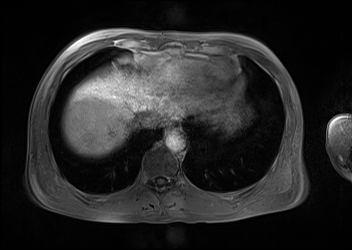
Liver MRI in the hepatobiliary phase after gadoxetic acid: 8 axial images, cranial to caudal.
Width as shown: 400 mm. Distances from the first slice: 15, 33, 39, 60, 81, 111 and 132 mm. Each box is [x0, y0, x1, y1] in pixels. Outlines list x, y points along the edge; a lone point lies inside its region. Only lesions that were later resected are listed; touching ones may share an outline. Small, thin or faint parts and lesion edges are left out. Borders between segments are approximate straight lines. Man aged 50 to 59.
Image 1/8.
Cuts Couinaud segments IV, VII and VIII. Focal liver lesion at [61, 97, 122, 152], lying in Couinaud segment VII, longest diameter 70 mm here, hypointense to the surrounding liver.
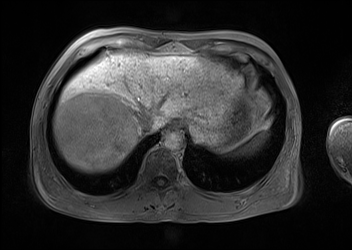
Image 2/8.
Cuts Couinaud segments I, II, IV, VII and VIII. Focal liver lesion at [51, 93, 135, 170], located in Couinaud segment VII, 95 mm across on this slice, hypointense relative to the liver.
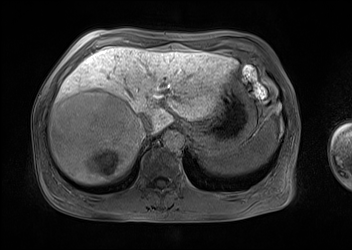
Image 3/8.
Cuts Couinaud segments I, II, IV, VII and VIII. Focal liver lesion at [49, 90, 139, 183], lying in Couinaud segment VII, longest diameter 112 mm here, darker than the surrounding parenchyma.
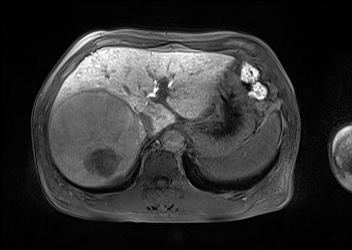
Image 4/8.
Cuts Couinaud segments I, II, IV, VII and VIII. Focal liver lesion at [51, 92, 137, 182], located in Couinaud segment VII, 108 mm across on this slice, hypointense to the surrounding liver.
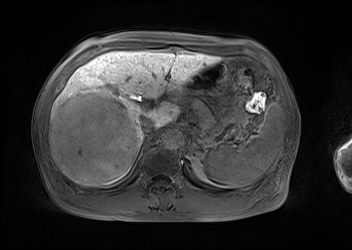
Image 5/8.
Cuts Couinaud segments I, III, IV, VII and VIII. Focal liver lesion at [51, 93, 135, 182], lying in Couinaud segment VII, measuring 104 mm on this slice, hypointense to the surrounding liver.
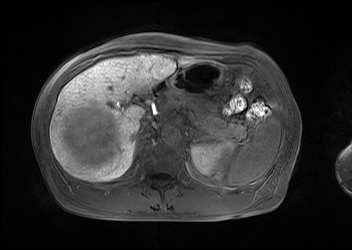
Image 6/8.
Cuts Couinaud segments III, IV, V and VI. Focal liver lesion at [59, 106, 121, 167], located in Couinaud segment VI, 79 mm across on this slice, hypointense relative to the liver.
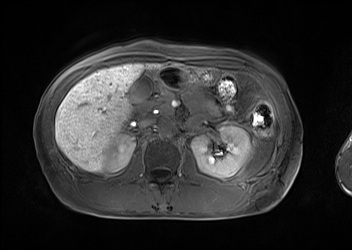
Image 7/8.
Cuts Couinaud segments IV, V and VI.
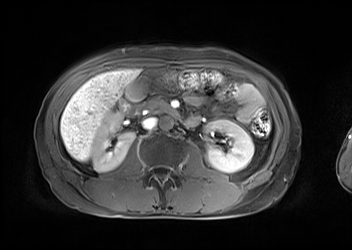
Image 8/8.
Cuts Couinaud segments V and VI.
Impression: focal liver lesion in Couinaud segment VII with extension into Couinaud segment VI, up to 112 mm across; later resected. Histology of the resected specimen: hepatocellular carcinoma.